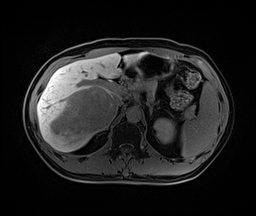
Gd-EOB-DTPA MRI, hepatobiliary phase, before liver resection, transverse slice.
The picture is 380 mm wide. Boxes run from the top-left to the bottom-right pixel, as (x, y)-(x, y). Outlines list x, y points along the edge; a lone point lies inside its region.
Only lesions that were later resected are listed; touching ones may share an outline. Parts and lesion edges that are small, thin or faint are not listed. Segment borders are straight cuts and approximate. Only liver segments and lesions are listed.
S3 is seen at (131, 59). S4 is seen at (107, 66). S5 lies at (66, 84). S6 is seen at (66, 125). The lesion is seen at (51, 88)-(116, 136), in S6, extending into S5, longest diameter 104 mm here, hypointense relative to the liver.